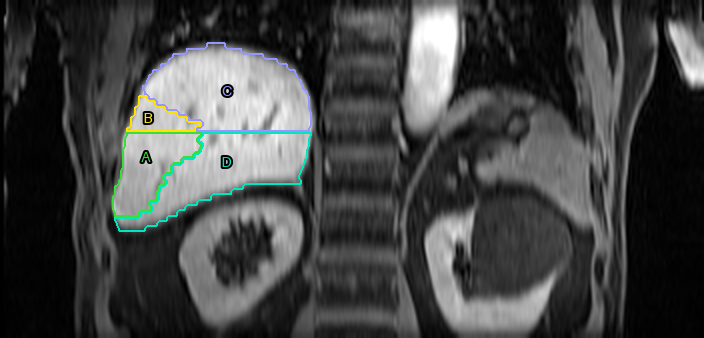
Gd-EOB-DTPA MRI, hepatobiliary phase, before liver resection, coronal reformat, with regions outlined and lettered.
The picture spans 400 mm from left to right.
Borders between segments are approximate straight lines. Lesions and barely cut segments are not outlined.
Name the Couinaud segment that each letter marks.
A: segment V
B: segment VIII
C: segment VII
D: segment VI